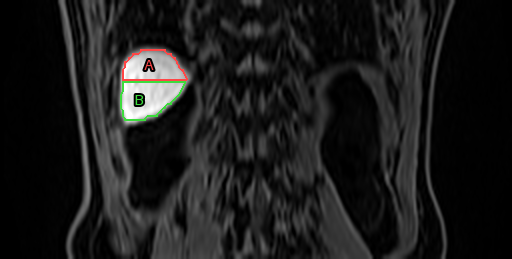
Preoperative liver MRI, hepatobiliary phase (gadoxetate), coronal reconstruction from the axial series, with regions outlined and lettered.
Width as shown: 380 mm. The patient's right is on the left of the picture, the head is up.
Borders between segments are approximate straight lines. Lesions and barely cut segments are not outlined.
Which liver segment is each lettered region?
A: segment VII
B: segment VI